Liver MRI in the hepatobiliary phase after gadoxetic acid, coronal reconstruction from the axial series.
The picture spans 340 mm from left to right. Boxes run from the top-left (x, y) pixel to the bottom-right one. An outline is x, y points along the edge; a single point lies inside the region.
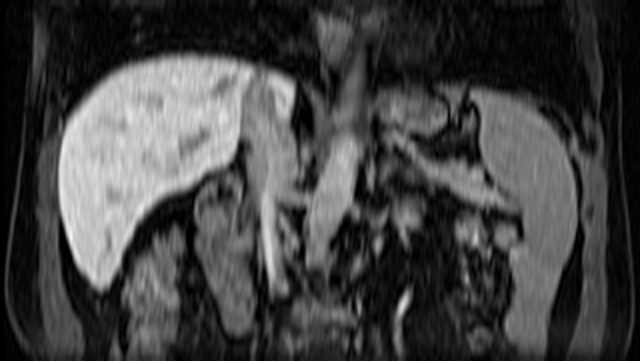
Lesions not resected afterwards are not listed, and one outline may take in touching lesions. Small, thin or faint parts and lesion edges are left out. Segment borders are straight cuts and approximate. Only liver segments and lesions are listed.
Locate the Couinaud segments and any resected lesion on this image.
Segment I: outline 275,73 282,73 285,79 290,79 295,91 289,117 276,117 274,111 272,80. Segment V occupies outline 63,141 235,141 235,145 230,157 193,157 190,163 129,163 126,157 67,157 60,163. Segment VI occupies outline 67,158 126,158 129,164 190,164 193,158 225,158 225,162 203,168 190,185 165,191 151,202 135,221 111,280 106,287 95,287 76,263 60,207 60,164. Segment VII lies at outline 201,56 226,56 229,62 236,62 239,68 249,69 241,106 229,106 214,86 208,83 202,71. Segment VIII lies at outline 147,56 198,56 207,83 221,100 229,107 241,107 237,139 64,140 72,114 96,86 119,68 128,68 131,62 144,62.
This slice passes through no resected lesion.